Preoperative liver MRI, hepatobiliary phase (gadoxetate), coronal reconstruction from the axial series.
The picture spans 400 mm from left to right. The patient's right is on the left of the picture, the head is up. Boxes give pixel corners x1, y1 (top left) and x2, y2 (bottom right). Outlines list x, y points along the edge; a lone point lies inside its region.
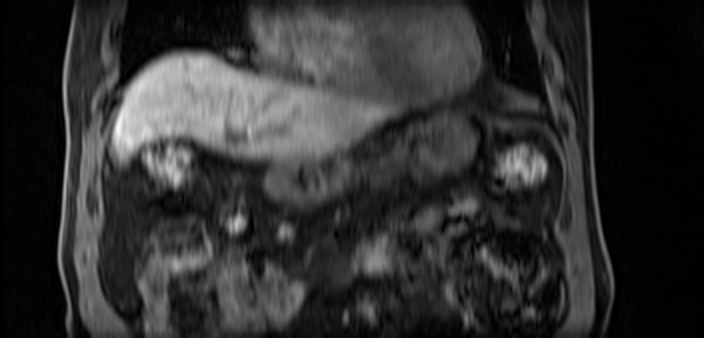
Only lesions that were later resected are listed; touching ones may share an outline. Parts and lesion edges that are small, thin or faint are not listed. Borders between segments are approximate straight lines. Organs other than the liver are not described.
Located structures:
- Couinaud segment II: outline 256,85 269,85 271,90 282,90 285,95 348,95 351,100 388,100 389,109 397,114 387,115 385,120 373,120 361,133 359,141 344,152 246,152 252,109 250,96
- Couinaud segment III: outline 233,153 336,153 337,157 331,157 328,163 307,163 304,168 277,168 268,157 232,157
- Couinaud segment IV: outline 163,53 208,53 251,80 249,130 239,143 245,152 219,152 182,136 163,136 160,142 140,142 126,163 118,162 110,138 122,96 138,70